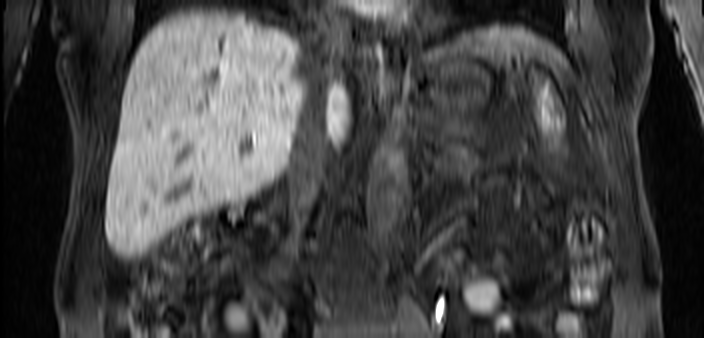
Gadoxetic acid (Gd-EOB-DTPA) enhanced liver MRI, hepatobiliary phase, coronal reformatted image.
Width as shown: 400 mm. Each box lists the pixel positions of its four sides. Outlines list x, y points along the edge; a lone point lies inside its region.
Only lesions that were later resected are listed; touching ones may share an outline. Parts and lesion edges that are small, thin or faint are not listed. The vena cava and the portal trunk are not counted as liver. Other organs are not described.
{"liver": "left=106, top=5, right=303, bottom=252 and left=326, top=85, right=349, bottom=142"}
No lesion that was later resected is cut by this slice.